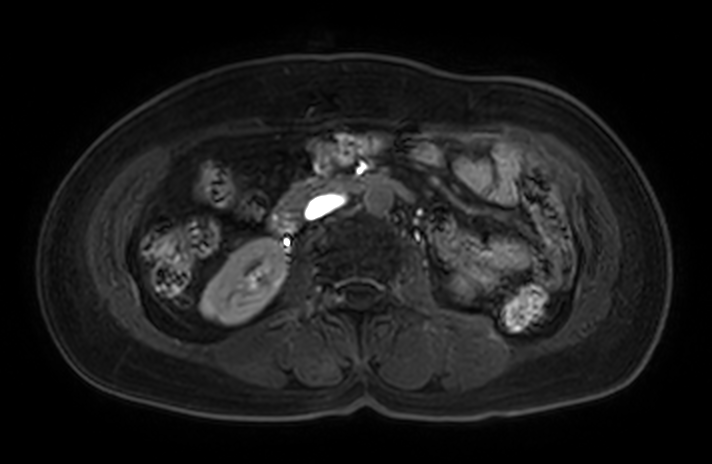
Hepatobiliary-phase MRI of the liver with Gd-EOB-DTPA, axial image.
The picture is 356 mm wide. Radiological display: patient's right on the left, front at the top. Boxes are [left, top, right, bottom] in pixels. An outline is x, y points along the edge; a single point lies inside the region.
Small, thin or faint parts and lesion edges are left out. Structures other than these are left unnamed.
The right paraspinal musculature lies at outline 294,326 317,326 324,338 330,328 345,330 353,340 353,357 343,356 347,365 341,366 341,381 306,387 296,370 286,367 283,385 260,385 236,379 214,361 214,350 224,340. The left paraspinal musculature occupies outline 422,320 442,332 505,342 511,355 493,375 463,389 448,389 442,383 447,371 436,371 421,387 396,387 384,381 378,375 384,360 376,328 397,326 401,334.